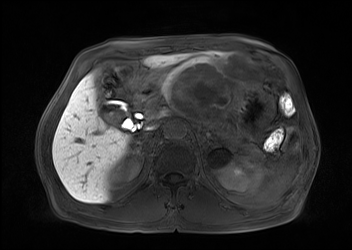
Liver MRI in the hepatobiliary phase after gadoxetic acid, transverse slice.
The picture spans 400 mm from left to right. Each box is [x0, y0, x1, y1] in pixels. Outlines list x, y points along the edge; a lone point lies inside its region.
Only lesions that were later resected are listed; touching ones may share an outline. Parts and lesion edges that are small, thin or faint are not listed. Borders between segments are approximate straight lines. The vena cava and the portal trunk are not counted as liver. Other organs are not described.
The liver occupies outline 97,66 99,66 95,81 98,113 105,122 126,134 124,151 109,167 105,175 107,199 99,203 78,200 67,190 54,167 52,155 52,143 56,128 72,91 80,81 and outline 203,48 230,48 244,53 262,70 262,79 258,84 253,86 252,88 237,88 229,111 216,124 191,122 179,115 169,105 162,93 161,87 167,74 172,69 172,66 152,67 142,61 149,55 198,50. The spleen lies at outline 289,155 294,160 294,175 292,176 290,182 288,183 282,194 263,204 253,202 253,197 260,190 265,181 276,174 277,168. The focal liver lesion occupies outline 233,51 249,56 261,68 262,79 250,88 238,87 229,108 222,118 210,122 201,122 177,112 169,105 166,87 177,71 197,62 214,63 220,60 225,53, lying in S3, longest diameter 114 mm here, hypointense relative to the liver.